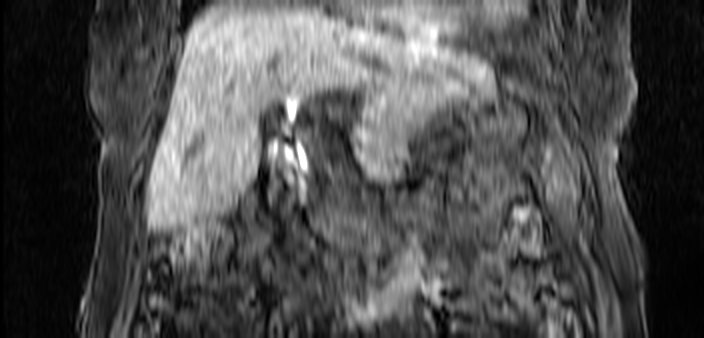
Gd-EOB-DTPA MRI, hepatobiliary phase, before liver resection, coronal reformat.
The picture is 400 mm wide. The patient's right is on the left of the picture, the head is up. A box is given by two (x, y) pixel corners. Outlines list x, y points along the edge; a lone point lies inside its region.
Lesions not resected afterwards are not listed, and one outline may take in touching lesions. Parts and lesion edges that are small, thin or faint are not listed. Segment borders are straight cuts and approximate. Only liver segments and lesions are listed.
S1 is seen at outline (359, 121) (375, 132) (388, 132) (391, 137) (395, 132) (405, 133) (403, 141) (409, 157) (405, 159) (400, 179) (369, 179) (358, 167) (352, 157) (352, 143) (356, 141) (354, 128). S2 occupies outline (323, 21) (374, 26) (379, 37) (402, 37) (405, 42) (436, 42) (439, 53) (472, 53) (493, 64) (495, 88) (479, 89) (477, 94) (350, 94) (352, 85) (340, 51) (344, 43) (328, 35). S3 lies at outline (341, 95) (488, 95) (489, 98) (461, 99) (439, 120) (429, 120) (426, 131) (413, 131) (410, 136) (404, 131) (395, 131) (391, 136) (388, 131) (375, 131) (372, 126) (365, 126) (360, 107) (343, 105). S4 is seen at outline (266, 0) (291, 0) (293, 5) (308, 5) (325, 17) (321, 25) (327, 35) (343, 43) (339, 51) (351, 85) (349, 94) (339, 96) (340, 105) (284, 104) (280, 98) (284, 88) (282, 54) (276, 46) (284, 27). S5: outline (166, 116) (260, 116) (261, 120) (255, 122) (255, 135) (261, 138) (261, 162) (253, 188) (230, 210) (221, 210) (212, 221) (187, 221) (184, 226) (159, 231) (150, 225) (148, 215) (150, 170). S8 occupies outline (236, 0) (265, 0) (281, 22) (281, 40) (275, 46) (281, 54) (283, 88) (279, 98) (283, 104) (262, 116) (166, 115) (176, 70) (196, 17) (212, 11) (215, 5) (234, 5).
This slice passes through no resected lesion.